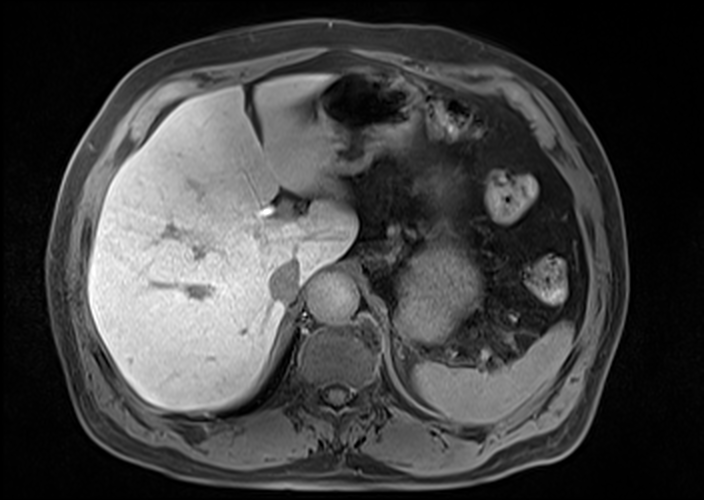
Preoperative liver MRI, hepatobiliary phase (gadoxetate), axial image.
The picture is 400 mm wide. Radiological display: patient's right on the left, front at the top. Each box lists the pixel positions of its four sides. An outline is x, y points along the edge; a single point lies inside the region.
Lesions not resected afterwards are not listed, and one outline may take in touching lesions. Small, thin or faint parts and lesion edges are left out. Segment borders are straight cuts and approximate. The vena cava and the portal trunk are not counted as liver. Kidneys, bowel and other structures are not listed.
{"liver": "outline (298, 74) (337, 74) (295, 104) (323, 156) (321, 181) (305, 191) (280, 183) (265, 217) (293, 222) (314, 200) (339, 200) (357, 218) (355, 239) (303, 285) (295, 261) (273, 270) (267, 287) (283, 313) (247, 395) (219, 407) (152, 403) (118, 367) (90, 307) (110, 184) (180, 104) (226, 88) (241, 88) (263, 146) (256, 88)", "spleen": "outline (556, 326) (569, 332) (565, 357) (503, 413) (491, 417) (446, 415) (418, 389) (414, 372) (422, 364) (499, 374)"}